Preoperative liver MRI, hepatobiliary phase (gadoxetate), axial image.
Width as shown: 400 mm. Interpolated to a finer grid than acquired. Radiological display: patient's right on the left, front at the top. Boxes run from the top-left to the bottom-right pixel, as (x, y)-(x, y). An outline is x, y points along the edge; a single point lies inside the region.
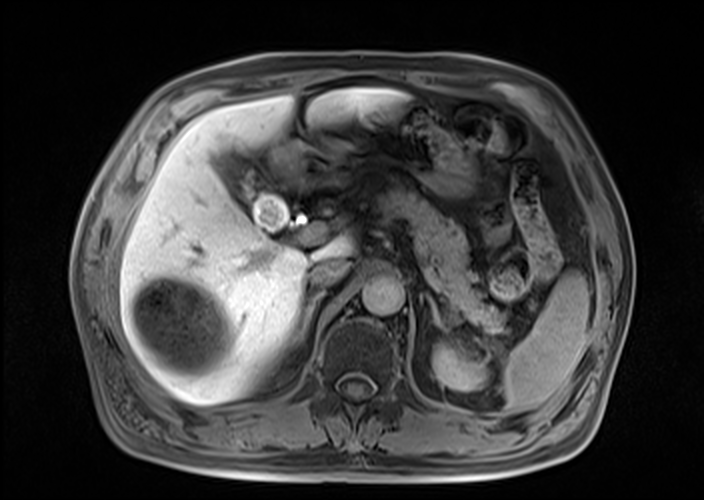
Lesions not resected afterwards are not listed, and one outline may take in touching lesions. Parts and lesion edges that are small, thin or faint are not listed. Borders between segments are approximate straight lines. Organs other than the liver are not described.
Couinaud segment I lies at (344, 245). Couinaud segment III lies at (338, 105). Couinaud segment IV: (254, 124). Couinaud segment V lies at (189, 230). Couinaud segment VI: (205, 342). Focal liver lesion: (128, 274)-(233, 379), in Couinaud segment VI, 68 mm across on this slice, darker than the surrounding parenchyma.